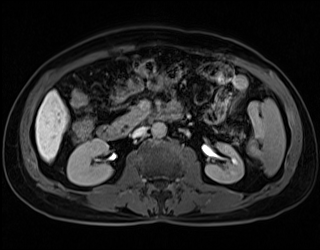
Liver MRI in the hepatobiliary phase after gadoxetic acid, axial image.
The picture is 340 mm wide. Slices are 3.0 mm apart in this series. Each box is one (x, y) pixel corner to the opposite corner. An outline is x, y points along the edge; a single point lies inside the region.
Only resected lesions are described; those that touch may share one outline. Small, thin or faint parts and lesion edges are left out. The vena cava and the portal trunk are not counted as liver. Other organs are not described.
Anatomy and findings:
- Liver: (36, 91) to (67, 160)
- Spleen: (263, 100) to (284, 174)
- Right paraspinal muscle group (erector spinae): (88, 190) to (158, 215)
- Left paraspinal muscle group (erector spinae): (163, 186) to (240, 215)